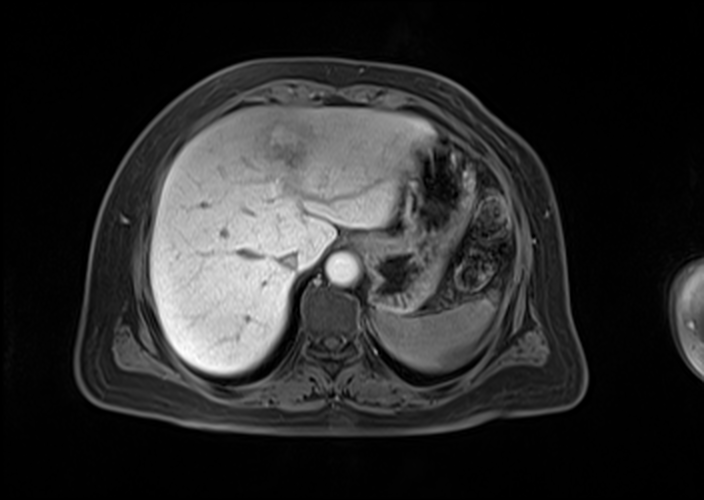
Preoperative liver MRI, hepatobiliary phase (gadoxetate), axial slice.
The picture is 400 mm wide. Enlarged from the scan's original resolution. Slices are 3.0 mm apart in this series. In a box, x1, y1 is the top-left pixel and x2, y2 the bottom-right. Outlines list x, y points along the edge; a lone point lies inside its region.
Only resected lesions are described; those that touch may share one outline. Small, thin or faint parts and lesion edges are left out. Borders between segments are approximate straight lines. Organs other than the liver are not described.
{"segment I": "x1=288 y1=216 x2=335 y2=271", "segment II": "x1=288 y1=108 x2=433 y2=227", "segment IV": "outline 256,106 287,108 287,139 303,212 303,217 289,226 287,235 174,159 190,138 222,116 238,108", "segment VII": "x1=150 y1=252 x2=295 y2=375", "segment VIII": "outline 174,160 289,236 289,251 285,255 245,251 152,255 150,242 158,200", "focal liver lesion": "x1=264 y1=120 x2=305 y2=167; located in segment IV, partly also segment II; 29 mm across on this slice"}